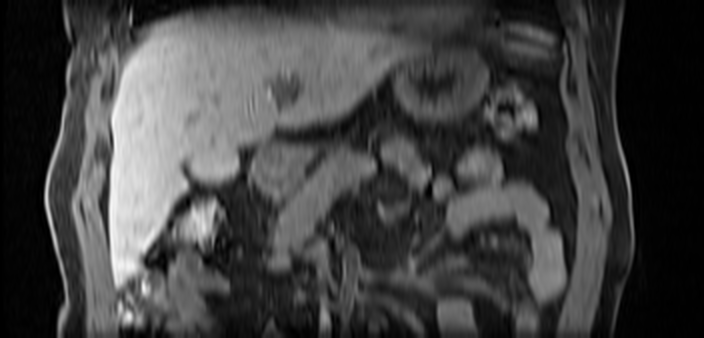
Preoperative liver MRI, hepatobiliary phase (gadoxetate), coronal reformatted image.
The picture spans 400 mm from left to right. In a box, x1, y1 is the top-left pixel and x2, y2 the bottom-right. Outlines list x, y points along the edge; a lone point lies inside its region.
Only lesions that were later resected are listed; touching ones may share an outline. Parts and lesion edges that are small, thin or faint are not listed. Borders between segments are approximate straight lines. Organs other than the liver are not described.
Anatomy and findings:
- Segment II: x1=292 y1=16 x2=427 y2=84
- Segment III: x1=280 y1=85 x2=367 y2=126
- Segment IV: x1=210 y1=11 x2=293 y2=142
- Segment V: outline 112,127 209,127 217,137 223,138 222,142 201,147 183,159 181,172 187,188 169,207 163,225 147,244 145,252 139,254 135,273 129,274 125,281 127,289 116,289 110,252
- Segment VIII: x1=112 y1=5 x2=209 y2=126